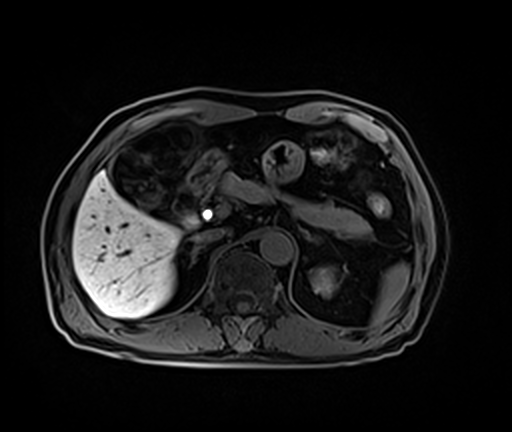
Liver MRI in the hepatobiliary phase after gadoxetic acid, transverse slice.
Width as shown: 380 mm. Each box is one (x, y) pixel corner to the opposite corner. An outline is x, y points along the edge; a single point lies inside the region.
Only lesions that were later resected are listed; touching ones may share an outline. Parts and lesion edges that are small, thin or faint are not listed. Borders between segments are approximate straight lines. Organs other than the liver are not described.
Couinaud segment V is seen at (104, 219). Couinaud segment VI lies at (125, 281).